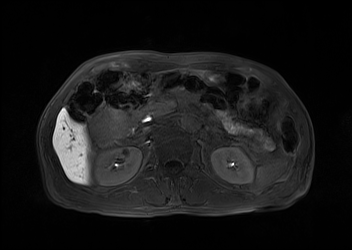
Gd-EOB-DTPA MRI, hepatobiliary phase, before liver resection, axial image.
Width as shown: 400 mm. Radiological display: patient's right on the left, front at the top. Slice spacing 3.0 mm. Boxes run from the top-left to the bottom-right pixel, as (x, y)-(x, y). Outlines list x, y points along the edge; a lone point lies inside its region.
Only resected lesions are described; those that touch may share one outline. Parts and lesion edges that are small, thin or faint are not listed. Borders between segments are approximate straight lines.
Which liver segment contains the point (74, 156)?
S6.
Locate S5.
Box (53, 108)-(88, 141) and point (107, 125).
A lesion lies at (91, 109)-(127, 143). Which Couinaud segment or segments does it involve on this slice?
S5.
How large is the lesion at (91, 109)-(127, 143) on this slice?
About 44 mm.
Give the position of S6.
(53, 141)-(89, 184).
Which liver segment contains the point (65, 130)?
S5.
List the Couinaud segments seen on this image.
S5 and S6.